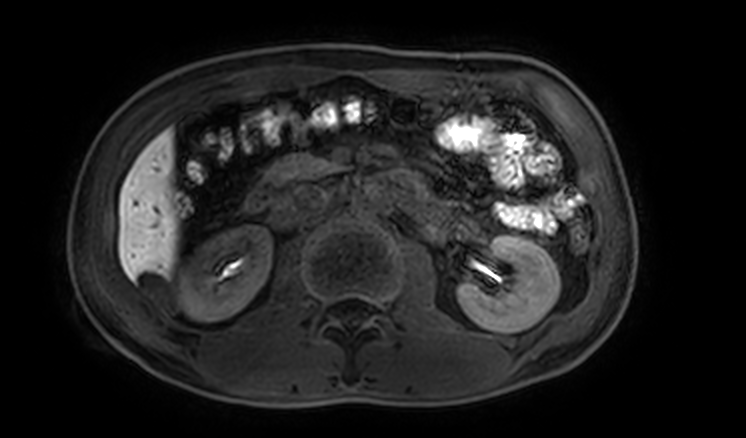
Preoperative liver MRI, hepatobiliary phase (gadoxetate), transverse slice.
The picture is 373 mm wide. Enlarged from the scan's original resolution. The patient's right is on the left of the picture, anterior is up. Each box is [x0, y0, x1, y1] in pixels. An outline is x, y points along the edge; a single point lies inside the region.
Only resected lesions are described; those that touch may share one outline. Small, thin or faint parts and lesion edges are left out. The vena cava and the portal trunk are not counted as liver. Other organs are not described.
{"liver": "outline 174,126 175,167 169,189 175,231 171,252 173,275 169,283 177,294 177,309 170,313 126,277 118,247 122,219 118,196 134,158 164,130", "right back muscle group (paraspinal)": "outline 278,324 301,326 343,348 343,365 335,389 242,391 214,379 198,365 196,356 202,346", "left back muscle group (paraspinal)": "outline 404,330 467,334 503,346 511,361 499,377 465,393 392,393 368,385 356,354 370,338", "focal liver lesion": "outline 140,272 157,272 171,284 177,294 175,298 177,309 173,313 170,313 155,297 144,293 138,287 136,276; longest diameter 26 mm here; hypointense to the surrounding liver"}